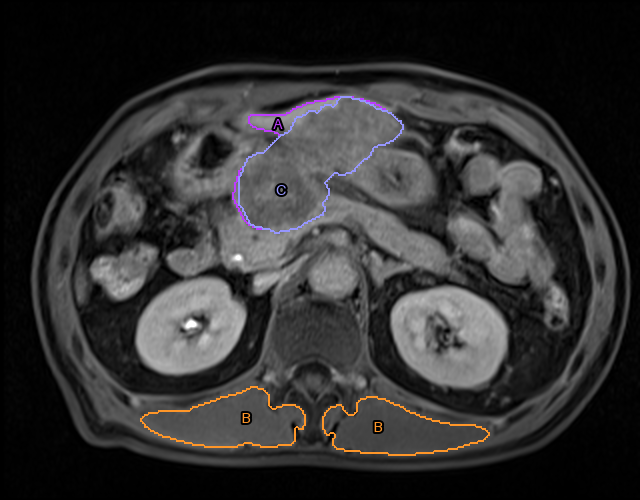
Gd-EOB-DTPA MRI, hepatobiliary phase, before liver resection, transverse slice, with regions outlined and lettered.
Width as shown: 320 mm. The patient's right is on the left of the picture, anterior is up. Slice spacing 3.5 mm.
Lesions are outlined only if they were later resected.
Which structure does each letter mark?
A: liver
B: paraspinal muscle group
C: liver lesion (later resected)